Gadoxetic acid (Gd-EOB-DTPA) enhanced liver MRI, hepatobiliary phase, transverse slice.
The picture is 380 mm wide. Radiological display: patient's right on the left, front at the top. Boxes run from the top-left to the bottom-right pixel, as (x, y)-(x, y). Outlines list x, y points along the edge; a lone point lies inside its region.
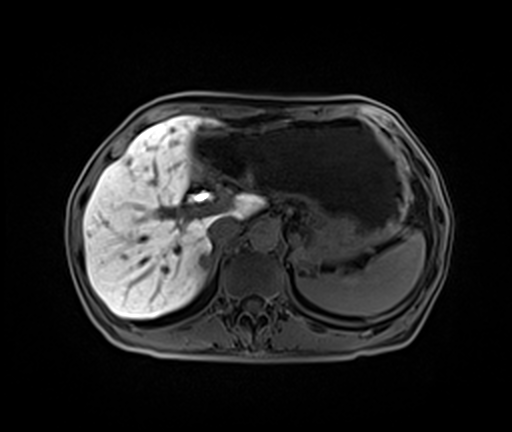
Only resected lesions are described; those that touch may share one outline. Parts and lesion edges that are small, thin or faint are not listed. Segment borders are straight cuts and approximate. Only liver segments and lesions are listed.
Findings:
- Segment I: (222, 194)-(269, 219)
- Segment III: (194, 114)-(225, 127)
- Segment IV: outline (192, 114) (195, 125) (189, 134) (189, 177) (185, 185) (182, 185) (128, 142) (138, 132) (147, 130) (160, 120) (185, 118)
- Segment V: outline (126, 142) (183, 186) (181, 199) (175, 206) (180, 218) (199, 220) (216, 212) (221, 215) (215, 221) (210, 221) (205, 229) (86, 251) (84, 214) (88, 194) (96, 185) (98, 176) (120, 159)
- Segment VI: outline (206, 228) (211, 236) (209, 263) (199, 291) (187, 301) (165, 313) (151, 317) (124, 317) (110, 311) (96, 293) (88, 275) (86, 252)
This slice passes through no resected lesion.